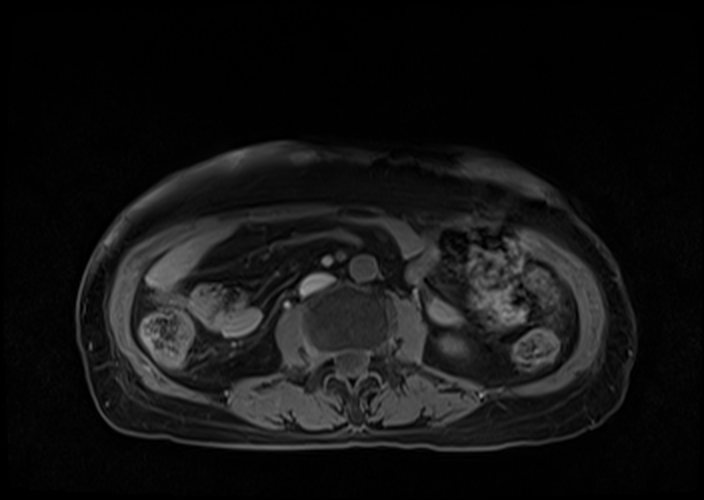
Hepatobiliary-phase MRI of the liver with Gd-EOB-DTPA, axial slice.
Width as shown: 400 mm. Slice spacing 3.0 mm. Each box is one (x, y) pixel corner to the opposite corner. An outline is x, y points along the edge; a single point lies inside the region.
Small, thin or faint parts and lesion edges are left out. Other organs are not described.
The right back muscle group (paraspinal) is seen at outline 284,382 301,388 308,396 316,392 339,396 339,413 345,421 321,429 306,427 295,417 284,419 277,425 262,425 248,419 234,407 234,402 240,396 271,392. The left back muscle group (paraspinal) occupies outline 410,376 425,378 426,382 442,394 471,396 473,409 449,421 438,421 433,417 426,417 425,413 405,423 386,423 385,419 374,419 374,400 386,390 401,392.